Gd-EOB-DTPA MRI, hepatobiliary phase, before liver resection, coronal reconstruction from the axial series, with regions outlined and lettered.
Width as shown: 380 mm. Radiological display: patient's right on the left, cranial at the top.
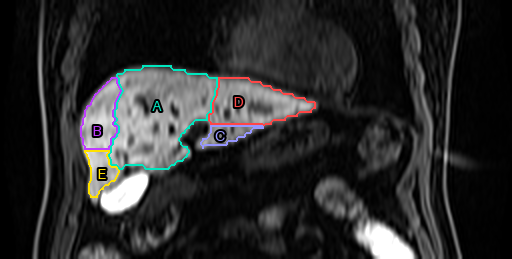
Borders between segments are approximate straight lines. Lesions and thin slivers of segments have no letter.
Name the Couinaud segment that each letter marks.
A: Couinaud segment IV
B: Couinaud segment VIII
C: Couinaud segment III
D: Couinaud segment II
E: Couinaud segment V